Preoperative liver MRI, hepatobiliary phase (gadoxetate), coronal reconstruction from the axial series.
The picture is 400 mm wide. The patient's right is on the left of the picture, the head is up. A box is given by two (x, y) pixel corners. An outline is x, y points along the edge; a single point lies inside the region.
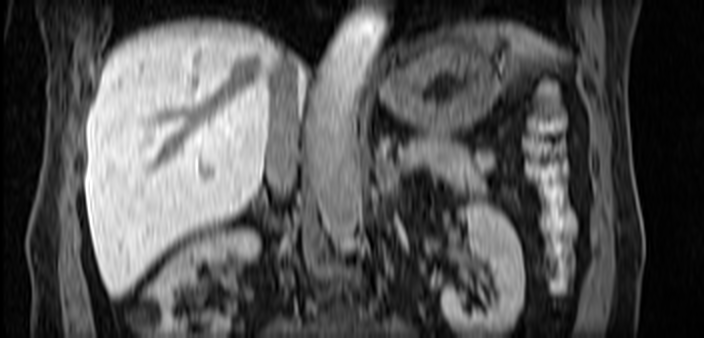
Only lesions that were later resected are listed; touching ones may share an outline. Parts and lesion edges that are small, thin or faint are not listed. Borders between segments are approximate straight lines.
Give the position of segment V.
Outline (88, 127) (267, 127) (261, 178) (253, 194) (232, 216) (183, 231) (151, 260) (129, 289) (123, 291) (120, 300) (113, 300) (100, 273) (90, 230) (86, 199).
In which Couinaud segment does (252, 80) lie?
Segment VII.
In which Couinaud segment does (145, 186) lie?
Segment V.
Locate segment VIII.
Outline (189, 16) (214, 16) (217, 21) (234, 21) (239, 27) (239, 67) (233, 70) (235, 88) (231, 98) (239, 111) (267, 111) (267, 126) (88, 126) (106, 64) (124, 38) (138, 37) (145, 26) (169, 26) (171, 21) (186, 21).
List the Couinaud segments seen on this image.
Segments I, V, VII and VIII.